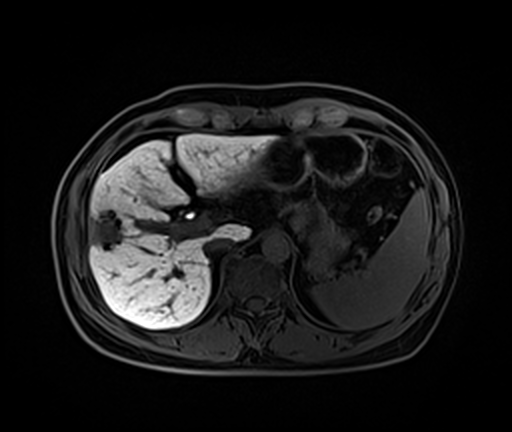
Hepatobiliary-phase MRI of the liver with Gd-EOB-DTPA, axial slice.
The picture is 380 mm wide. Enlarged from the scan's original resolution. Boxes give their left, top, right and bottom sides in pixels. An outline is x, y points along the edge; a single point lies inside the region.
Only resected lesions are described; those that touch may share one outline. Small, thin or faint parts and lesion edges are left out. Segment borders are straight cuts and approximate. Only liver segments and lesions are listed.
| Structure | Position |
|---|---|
| Couinaud segment I | outline (224, 224) (243, 224) (251, 230) (251, 233) (247, 239) (242, 239) (241, 241) (232, 241) (231, 239) (206, 239) (216, 228) (219, 228) |
| Couinaud segment III | outline (186, 134) (273, 136) (273, 139) (259, 154) (251, 169) (229, 189) (200, 191) (196, 180) (180, 163) (176, 151) (176, 140) |
| Couinaud segment IV | outline (152, 140) (169, 142) (171, 157) (165, 167) (173, 183) (185, 192) (185, 203) (166, 205) (110, 171) (110, 168) (128, 152) |
| Couinaud segment V | outline (108, 170) (165, 204) (161, 209) (167, 214) (167, 219) (145, 220) (148, 234) (165, 236) (170, 246) (184, 240) (203, 238) (205, 241) (201, 251) (90, 261) (90, 202) (98, 178) |
| Couinaud segment VI | outline (190, 252) (203, 252) (207, 260) (209, 293) (205, 305) (193, 319) (173, 327) (144, 327) (118, 315) (106, 303) (90, 263) |
| hepatic lesion | outline (102, 210) (115, 210) (121, 220) (121, 227) (125, 230) (125, 235) (121, 238) (123, 243) (118, 245) (115, 251) (88, 247) (88, 220) (97, 218); in Couinaud segment V; measuring 34 mm on this slice; darker than the surrounding parenchyma |